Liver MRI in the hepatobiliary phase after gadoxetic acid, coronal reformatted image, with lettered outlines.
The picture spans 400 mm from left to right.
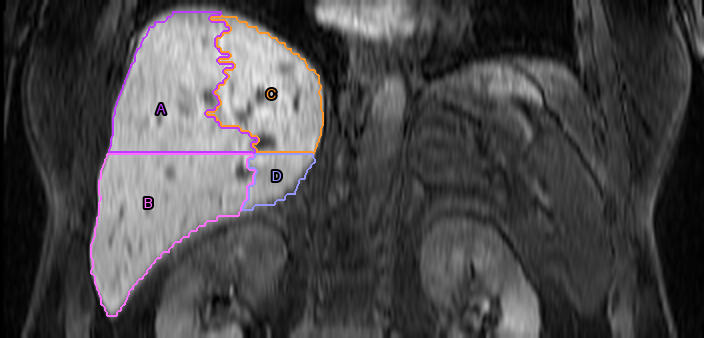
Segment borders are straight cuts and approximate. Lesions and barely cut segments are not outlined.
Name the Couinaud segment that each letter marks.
A: segment VIII
B: segment V
C: segment VII
D: segment VI